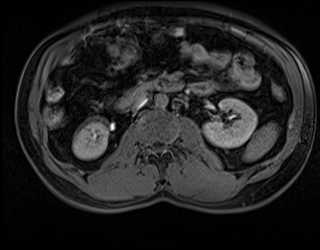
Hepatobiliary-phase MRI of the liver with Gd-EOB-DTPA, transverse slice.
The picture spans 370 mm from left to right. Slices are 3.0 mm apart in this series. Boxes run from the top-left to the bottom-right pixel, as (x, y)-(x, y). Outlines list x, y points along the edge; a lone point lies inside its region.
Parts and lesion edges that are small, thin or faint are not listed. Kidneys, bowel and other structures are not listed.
{"spleen": "outline (270, 125) (273, 126) (275, 129) (275, 136) (271, 143) (261, 153) (258, 158) (248, 160) (245, 159) (244, 156) (247, 151) (248, 146) (250, 145) (251, 140) (255, 137) (255, 135) (258, 133) (259, 131) (263, 130)", "right paraspinal muscle group": "(87, 160)-(159, 200)", "left paraspinal muscle group": "(166, 159)-(236, 200)"}